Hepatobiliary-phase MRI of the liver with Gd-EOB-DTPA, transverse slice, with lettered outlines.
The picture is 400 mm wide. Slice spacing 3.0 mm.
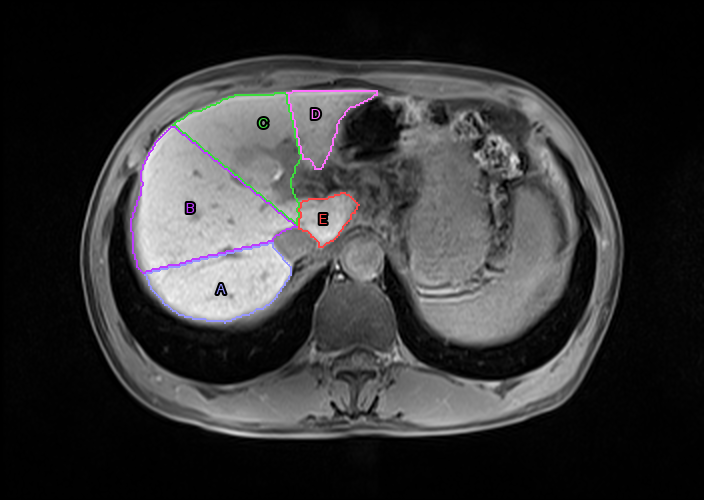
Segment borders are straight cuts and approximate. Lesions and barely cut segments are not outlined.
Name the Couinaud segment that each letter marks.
A: S7
B: S8
C: S4
D: S3
E: S1